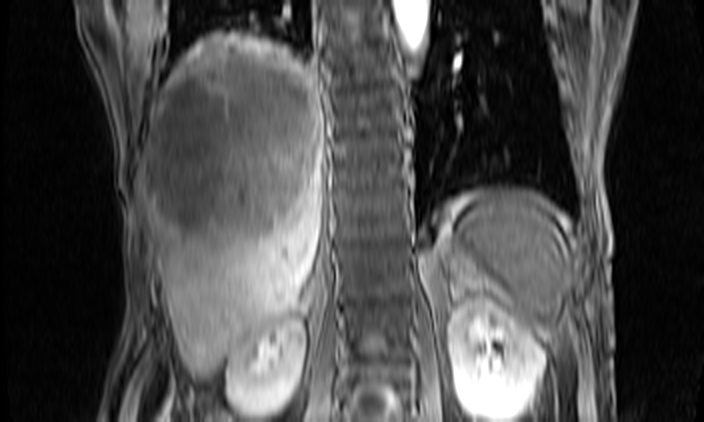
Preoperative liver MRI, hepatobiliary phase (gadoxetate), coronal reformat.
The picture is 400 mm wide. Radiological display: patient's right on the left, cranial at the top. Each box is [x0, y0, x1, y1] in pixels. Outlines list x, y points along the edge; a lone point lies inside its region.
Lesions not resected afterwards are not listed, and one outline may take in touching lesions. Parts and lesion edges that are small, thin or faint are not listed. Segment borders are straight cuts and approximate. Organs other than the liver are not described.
{"segment VI": "outline 161,274 306,274 307,278 299,286 299,299 294,305 285,305 277,315 267,315 256,326 249,326 225,354 215,373 199,379 182,362 170,320 164,288 166,280 160,278", "segment VII": "outline 225,32 258,32 278,47 286,47 315,85 323,143 321,230 308,274 159,274 156,254 150,251 152,233 138,175 164,98 164,85 191,47 197,47 203,37 222,37", "liver lesion": "outline 199,47 272,47 309,85 317,141 305,172 313,183 299,209 245,257 163,268 152,251 160,217 146,209 158,196 146,180 156,122 178,83 174,75; in segment VII; longest diameter 140 mm here; hypointense relative to the liver"}